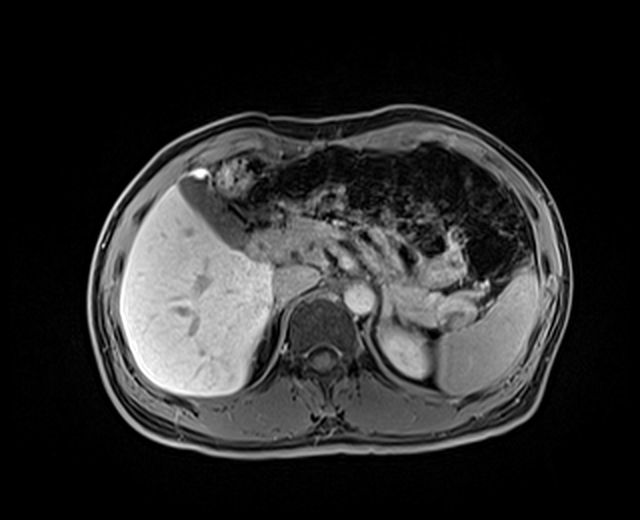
Liver MRI in the hepatobiliary phase after gadoxetic acid, transverse slice.
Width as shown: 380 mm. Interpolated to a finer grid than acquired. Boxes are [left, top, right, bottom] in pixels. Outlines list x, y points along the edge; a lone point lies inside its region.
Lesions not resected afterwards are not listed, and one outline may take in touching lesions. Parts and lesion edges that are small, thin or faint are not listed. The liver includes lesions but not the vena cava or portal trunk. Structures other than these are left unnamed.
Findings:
- Liver: outline 174,184 179,186 183,203 203,218 230,248 243,252 254,262 271,264 271,313 247,362 243,383 233,393 178,395 152,383 138,369 124,335 120,313 124,264 134,245 138,226 142,225 156,200
- Spleen: outline 520,274 531,276 537,284 535,311 523,343 513,359 477,387 450,393 438,377 438,356 442,355 444,340 448,334 479,322